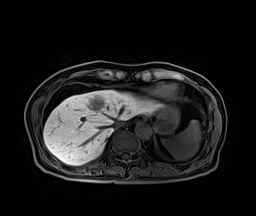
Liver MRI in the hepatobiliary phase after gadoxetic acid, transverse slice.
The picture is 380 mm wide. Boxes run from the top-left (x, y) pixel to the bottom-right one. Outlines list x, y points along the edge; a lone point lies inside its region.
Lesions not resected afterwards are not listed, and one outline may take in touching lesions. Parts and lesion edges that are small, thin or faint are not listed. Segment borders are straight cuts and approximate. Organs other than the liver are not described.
Segment II (left lateral section, superior) is seen at (112, 90) to (161, 119). Segment IV (left medial section) occupies outline 100,90 111,90 116,117 109,116 100,109 97,108 95,106 92,105 90,103 84,100 81,97 77,95 88,93 89,92 99,91. Segment VII (right posterior section, superior) occupies (43, 127) to (112, 165). Segment VIII (right anterior section, superior) occupies outline 76,95 87,103 100,110 109,117 112,118 112,123 108,126 45,126 46,121 51,112 64,100. The hepatic lesion lies at (87, 95) to (105, 111), lying in segment IV, extending into segment VIII, longest diameter 29 mm here, hypointense relative to the liver.